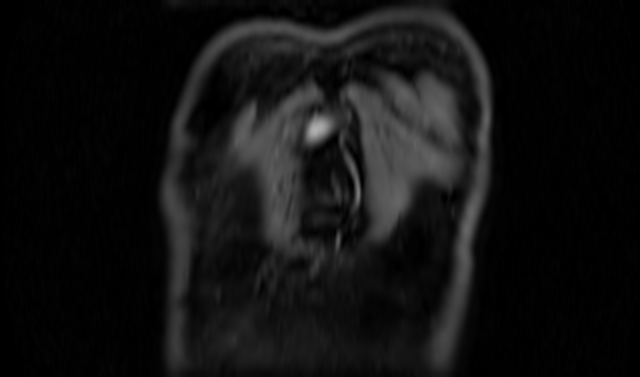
Liver MRI in the hepatobiliary phase after gadoxetic acid, coronal reformatted image.
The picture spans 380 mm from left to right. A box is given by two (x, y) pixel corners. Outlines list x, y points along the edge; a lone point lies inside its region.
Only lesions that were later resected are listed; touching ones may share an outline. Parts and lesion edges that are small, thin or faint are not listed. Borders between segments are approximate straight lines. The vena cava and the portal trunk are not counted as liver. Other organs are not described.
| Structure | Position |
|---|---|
| liver | (302, 118)-(333, 140) |
This slice passes through no resected lesion.